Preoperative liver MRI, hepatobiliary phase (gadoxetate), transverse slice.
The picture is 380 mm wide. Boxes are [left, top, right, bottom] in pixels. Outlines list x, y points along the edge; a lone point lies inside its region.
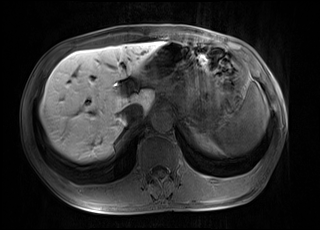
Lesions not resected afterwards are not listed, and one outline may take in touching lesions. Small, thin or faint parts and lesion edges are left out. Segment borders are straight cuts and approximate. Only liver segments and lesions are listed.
{"S1": "(145, 98)", "S3": "(134, 55)", "S4": "(104, 64)", "S7": "(84, 137)", "S8": "(70, 89)"}
No lesion that was later resected is cut by this slice.